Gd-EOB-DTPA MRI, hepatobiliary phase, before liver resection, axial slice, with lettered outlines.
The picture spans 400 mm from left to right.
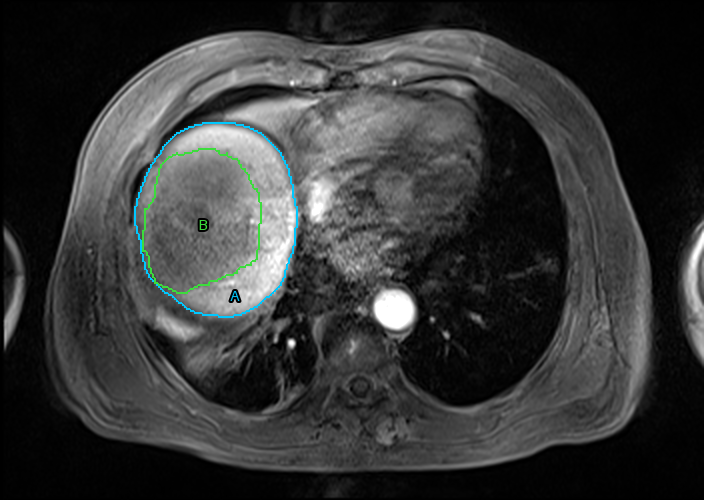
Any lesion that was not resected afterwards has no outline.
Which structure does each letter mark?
A: liver
B: liver lesion (later resected)